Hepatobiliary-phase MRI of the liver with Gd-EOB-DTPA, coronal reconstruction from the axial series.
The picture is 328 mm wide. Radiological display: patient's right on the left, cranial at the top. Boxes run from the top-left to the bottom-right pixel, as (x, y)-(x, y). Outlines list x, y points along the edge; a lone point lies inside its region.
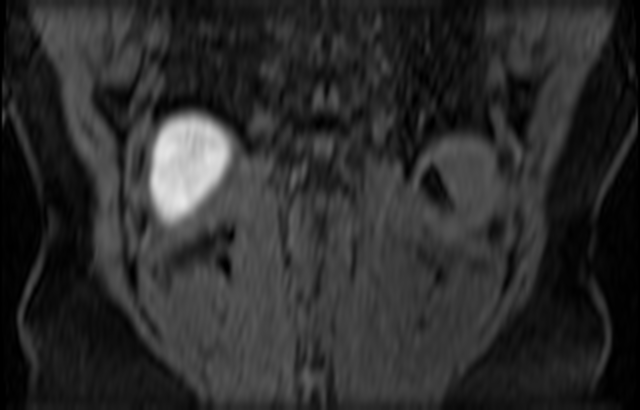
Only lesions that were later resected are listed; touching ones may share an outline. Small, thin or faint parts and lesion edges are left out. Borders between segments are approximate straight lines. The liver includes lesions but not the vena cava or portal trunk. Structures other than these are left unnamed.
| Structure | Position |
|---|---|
| liver | (146, 116)-(235, 218) |
| spleen | (444, 144)-(495, 218) |
No lesion that was later resected is cut by this slice.